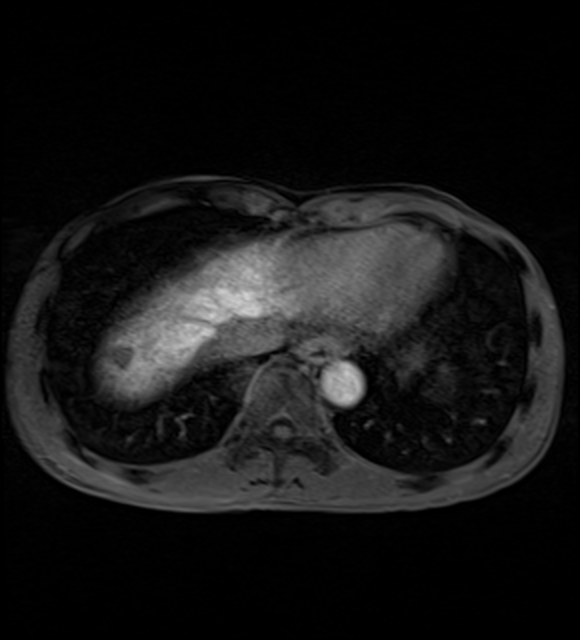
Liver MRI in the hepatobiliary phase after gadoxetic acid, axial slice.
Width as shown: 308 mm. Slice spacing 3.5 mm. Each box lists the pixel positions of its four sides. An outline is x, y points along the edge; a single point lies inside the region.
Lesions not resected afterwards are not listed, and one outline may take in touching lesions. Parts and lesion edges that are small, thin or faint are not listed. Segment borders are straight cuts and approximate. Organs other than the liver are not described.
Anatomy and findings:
- Couinaud segment II: outline (248, 252) (269, 252) (277, 258) (285, 287) (297, 300) (293, 315) (281, 309) (265, 315) (240, 313) (228, 262)
- Couinaud segment IV: outline (218, 262) (227, 262) (239, 313) (216, 323) (211, 331) (142, 317) (170, 288) (189, 282)
- Couinaud segment VIII: outline (138, 318) (189, 326) (207, 335) (173, 373) (159, 379) (118, 381) (112, 373) (112, 364) (106, 359) (106, 350) (116, 343) (122, 330)
- Hepatic lesion: outline (112, 344) (125, 344) (133, 348) (133, 359) (125, 369) (120, 369) (106, 359) (106, 350); in Couinaud segment VIII; measuring 16 mm on this slice; darker than the surrounding parenchyma